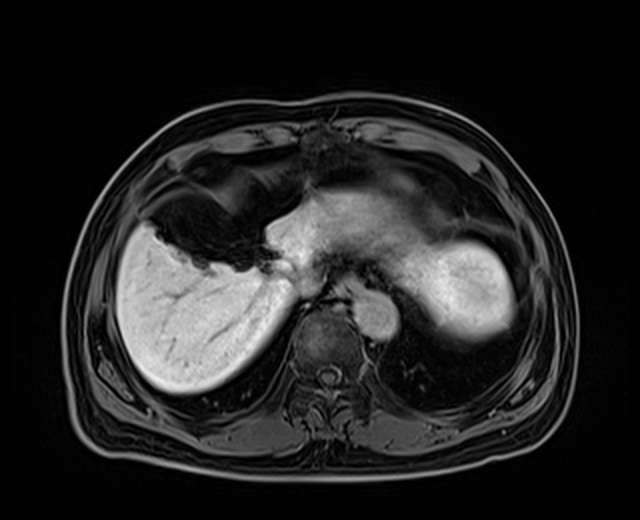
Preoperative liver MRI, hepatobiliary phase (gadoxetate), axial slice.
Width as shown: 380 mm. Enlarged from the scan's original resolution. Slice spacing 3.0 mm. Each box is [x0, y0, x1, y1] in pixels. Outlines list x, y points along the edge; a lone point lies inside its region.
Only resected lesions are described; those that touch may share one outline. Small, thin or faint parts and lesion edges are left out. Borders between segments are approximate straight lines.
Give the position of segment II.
Outline 334,192 357,192 383,200 397,223 428,246 475,244 491,252 509,286 511,311 507,323 481,335 458,333 438,319 417,293 400,283 381,251 355,243 314,249 306,204.
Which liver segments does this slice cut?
Segments II, IV, VII and VIII.
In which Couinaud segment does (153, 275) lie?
Segment VIII.